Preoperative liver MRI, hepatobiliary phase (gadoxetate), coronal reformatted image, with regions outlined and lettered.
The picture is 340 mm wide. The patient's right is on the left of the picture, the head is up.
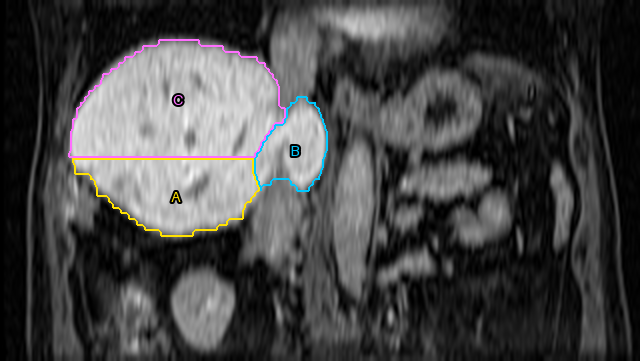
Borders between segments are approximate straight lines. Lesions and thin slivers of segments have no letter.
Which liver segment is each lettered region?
A: segment V (right anterior section, inferior)
B: segment I (caudate lobe)
C: segment VIII (right anterior section, superior)